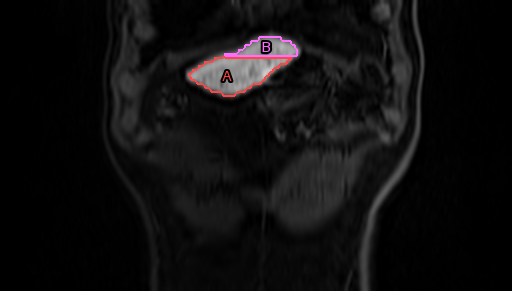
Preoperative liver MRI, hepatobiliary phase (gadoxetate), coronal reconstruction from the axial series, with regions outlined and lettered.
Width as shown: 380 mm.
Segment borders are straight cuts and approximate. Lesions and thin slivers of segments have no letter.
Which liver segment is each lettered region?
A: Couinaud segment III
B: Couinaud segment II